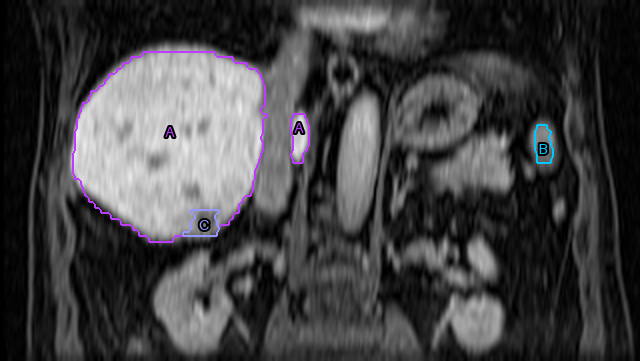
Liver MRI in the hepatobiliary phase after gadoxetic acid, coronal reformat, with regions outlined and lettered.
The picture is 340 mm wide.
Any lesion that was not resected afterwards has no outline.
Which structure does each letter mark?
A: liver
B: spleen
C: liver lesion (later resected)